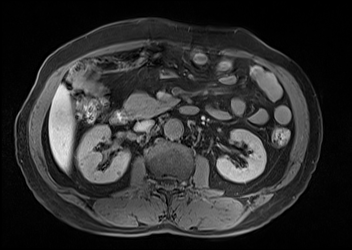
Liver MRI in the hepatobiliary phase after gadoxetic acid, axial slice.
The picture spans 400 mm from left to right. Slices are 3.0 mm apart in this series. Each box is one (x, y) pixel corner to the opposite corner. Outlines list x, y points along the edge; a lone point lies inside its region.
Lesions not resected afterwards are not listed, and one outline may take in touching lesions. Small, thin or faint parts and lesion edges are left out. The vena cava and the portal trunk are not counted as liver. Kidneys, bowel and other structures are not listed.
The liver lies at outline 61,85 67,91 73,121 69,161 66,169 61,167 56,160 49,135 50,110 56,91. The right paraspinal muscle group (erector spinae) occupies outline 134,197 141,197 146,200 151,197 155,197 163,203 163,214 159,217 157,223 144,224 140,222 137,226 113,224 100,215 95,208 96,204 101,201. The left paraspinal muscle group (erector spinae) is seen at outline 192,197 208,201 229,200 239,204 242,207 242,212 235,221 226,226 216,228 200,228 196,225 185,227 177,222 172,201 176,198 184,198 188,202.